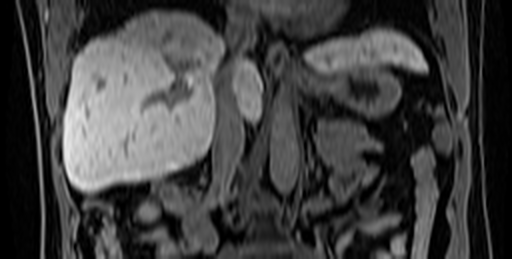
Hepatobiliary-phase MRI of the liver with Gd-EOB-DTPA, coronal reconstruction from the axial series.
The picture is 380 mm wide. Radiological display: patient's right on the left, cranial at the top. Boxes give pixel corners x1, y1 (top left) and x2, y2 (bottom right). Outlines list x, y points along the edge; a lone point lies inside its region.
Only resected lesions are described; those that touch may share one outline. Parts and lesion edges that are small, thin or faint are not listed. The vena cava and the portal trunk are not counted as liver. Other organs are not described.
{"liver": "outline 149,8 192,12 198,20 210,24 215,35 221,37 213,41 221,59 215,65 215,124 213,120 209,126 209,144 192,165 173,169 160,177 113,181 95,193 76,189 66,172 68,167 62,144 72,61 87,40 125,28 135,16 145,16 and outline 232,61 253,61 257,65 263,82 259,86 261,95 257,102 261,106 261,120 246,120 244,116 238,116 232,95 236,91 232,87 and outline 369,28 394,28 396,32 410,36 429,65 427,71 411,72 409,64 342,64 338,72 325,72 323,68 313,68 302,59 312,45 322,45 325,40 333,40 335,36 359,36", "spleen": "outline 439,105 441,106 441,116 445,118 449,126 450,149 443,149 432,132 432,130 438,128 438,122 434,118 438,116"}
This slice passes through no resected lesion.